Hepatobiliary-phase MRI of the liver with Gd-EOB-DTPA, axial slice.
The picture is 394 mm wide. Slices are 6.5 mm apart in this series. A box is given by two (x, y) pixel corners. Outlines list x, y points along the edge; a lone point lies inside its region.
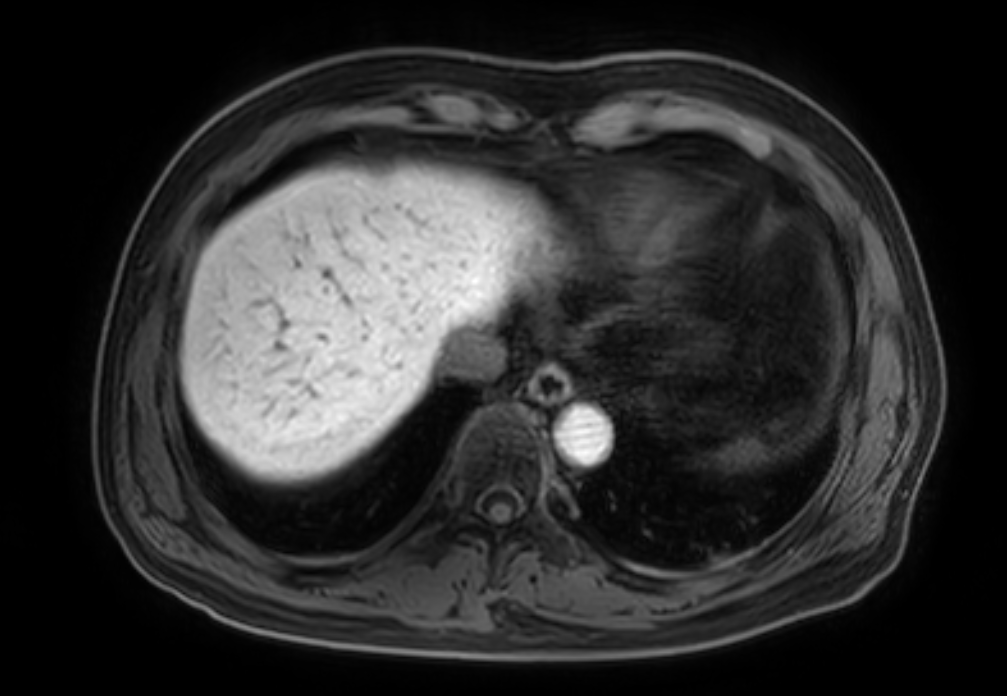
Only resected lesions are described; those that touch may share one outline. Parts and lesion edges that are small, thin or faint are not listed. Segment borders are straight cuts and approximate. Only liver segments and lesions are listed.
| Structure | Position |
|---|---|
| segment II | outline (430, 157) (522, 182) (548, 206) (523, 272) (503, 297) (501, 316) (493, 327) (483, 321) (449, 326) (370, 176) (398, 166) (408, 172) |
| segment IV | outline (332, 167) (369, 175) (450, 329) (435, 355) (208, 249) (222, 227) (268, 194) (304, 174) |
| segment VII | outline (415, 392) (375, 432) (335, 459) (307, 468) (267, 466) (269, 473) (264, 473) (227, 454) |
| segment VIII | outline (208, 250) (434, 355) (423, 384) (417, 391) (223, 452) (196, 421) (180, 378) (183, 305) |
No resected lesion lies on this slice.